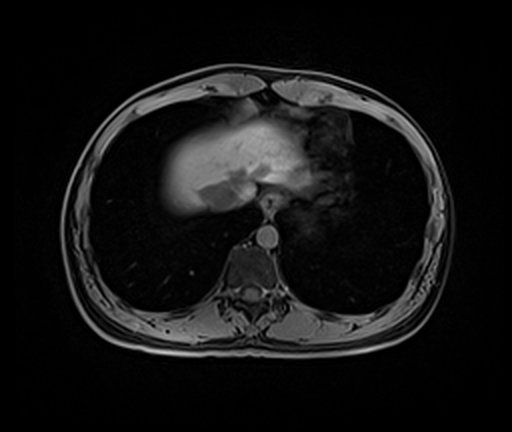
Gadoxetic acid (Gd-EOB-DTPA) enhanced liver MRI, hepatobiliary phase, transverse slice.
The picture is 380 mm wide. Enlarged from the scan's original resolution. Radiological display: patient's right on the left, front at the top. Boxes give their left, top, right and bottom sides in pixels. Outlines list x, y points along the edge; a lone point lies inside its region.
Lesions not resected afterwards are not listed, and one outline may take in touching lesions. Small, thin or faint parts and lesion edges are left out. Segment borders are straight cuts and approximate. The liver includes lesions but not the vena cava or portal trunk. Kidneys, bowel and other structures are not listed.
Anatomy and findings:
- Liver: left=166, top=124, right=303, bottom=211
No resected lesion lies on this slice.